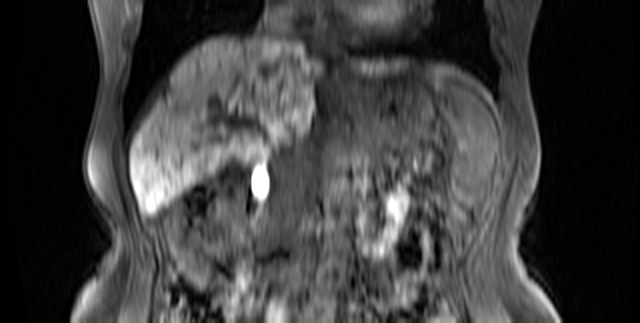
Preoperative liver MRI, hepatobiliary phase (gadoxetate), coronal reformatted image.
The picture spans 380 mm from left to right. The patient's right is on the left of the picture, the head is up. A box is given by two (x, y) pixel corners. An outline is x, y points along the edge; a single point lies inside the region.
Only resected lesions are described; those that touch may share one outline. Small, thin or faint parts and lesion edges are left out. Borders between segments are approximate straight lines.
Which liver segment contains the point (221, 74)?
Couinaud segment VIII.
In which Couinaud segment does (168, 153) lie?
Couinaud segment V.
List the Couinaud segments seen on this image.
Couinaud segments I, II, IV, V and VIII.
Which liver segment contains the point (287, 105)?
Couinaud segment I.